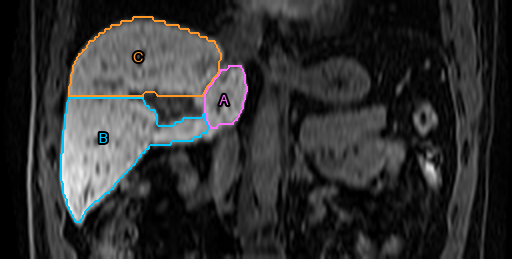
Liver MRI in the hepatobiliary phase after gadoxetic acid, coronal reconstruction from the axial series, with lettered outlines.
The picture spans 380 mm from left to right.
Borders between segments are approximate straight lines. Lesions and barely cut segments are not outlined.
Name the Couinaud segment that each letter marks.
A: segment 1
B: segment 5
C: segment 8